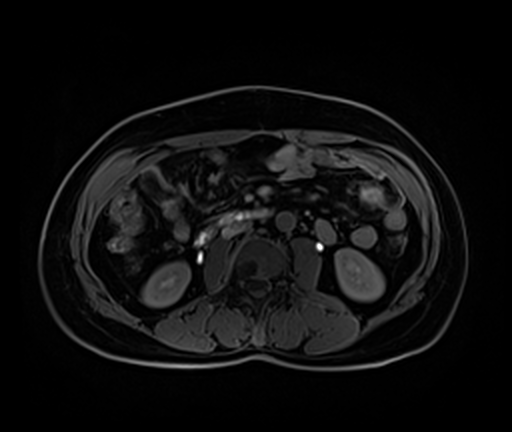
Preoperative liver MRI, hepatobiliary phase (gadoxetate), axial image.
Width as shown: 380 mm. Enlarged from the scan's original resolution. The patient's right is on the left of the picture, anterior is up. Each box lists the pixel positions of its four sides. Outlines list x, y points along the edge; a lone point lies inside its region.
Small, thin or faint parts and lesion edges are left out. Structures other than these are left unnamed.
{"right paraspinal muscle group": "left=156, top=302, right=251, bottom=353", "left paraspinal muscle group": "left=270, top=306, right=359, bottom=353"}